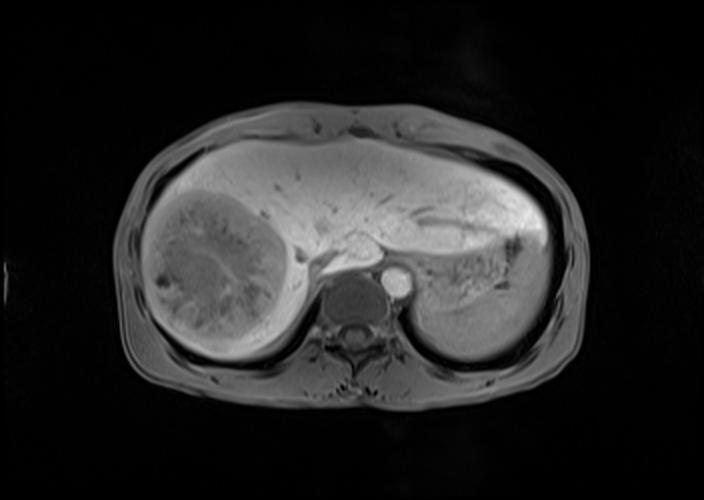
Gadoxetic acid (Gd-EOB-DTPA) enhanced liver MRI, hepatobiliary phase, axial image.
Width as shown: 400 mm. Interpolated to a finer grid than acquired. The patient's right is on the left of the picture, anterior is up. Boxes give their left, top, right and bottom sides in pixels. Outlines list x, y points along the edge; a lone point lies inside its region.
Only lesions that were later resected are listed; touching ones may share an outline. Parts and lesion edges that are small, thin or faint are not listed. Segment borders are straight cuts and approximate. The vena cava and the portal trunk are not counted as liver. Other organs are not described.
The liver is seen at outline (342, 138) (451, 160) (503, 180) (545, 216) (545, 245) (533, 231) (455, 255) (392, 251) (378, 243) (379, 263) (318, 273) (336, 255) (336, 248) (328, 247) (305, 254) (305, 301) (261, 347) (241, 355) (210, 355) (166, 331) (144, 295) (142, 236) (180, 174) (200, 158) (240, 142) (317, 144). The spleen is seen at outline (524, 250) (539, 254) (539, 275) (529, 290) (529, 309) (525, 310) (519, 325) (503, 345) (484, 349) (483, 353) (466, 353) (465, 349) (442, 345) (422, 329) (422, 310) (432, 316) (453, 316) (513, 286) (514, 266). The hepatic lesion is seen at outline (198, 188) (231, 194) (246, 210) (263, 218) (283, 246) (285, 267) (277, 299) (263, 314) (259, 325) (233, 347) (214, 347) (180, 335) (162, 317) (150, 293) (148, 264) (156, 212) (166, 202), lying in segment VII, 93 mm across on this slice, darker than the surrounding parenchyma.